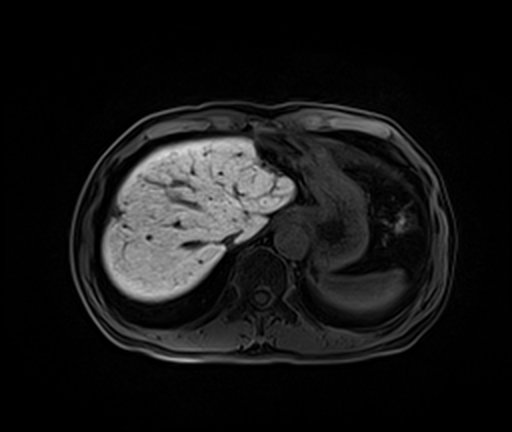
Gd-EOB-DTPA MRI, hepatobiliary phase, before liver resection, axial slice.
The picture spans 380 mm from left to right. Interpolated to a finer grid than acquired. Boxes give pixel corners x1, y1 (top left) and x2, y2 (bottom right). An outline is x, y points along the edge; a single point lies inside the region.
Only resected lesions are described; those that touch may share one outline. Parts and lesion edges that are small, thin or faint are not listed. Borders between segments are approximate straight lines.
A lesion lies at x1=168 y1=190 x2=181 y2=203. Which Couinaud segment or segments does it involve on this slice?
Couinaud segment VIII with extension into Couinaud segment IV.
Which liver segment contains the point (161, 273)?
Couinaud segment VII.
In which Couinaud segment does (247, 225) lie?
Couinaud segment I.
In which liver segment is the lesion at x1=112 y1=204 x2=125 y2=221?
Couinaud segment VIII.
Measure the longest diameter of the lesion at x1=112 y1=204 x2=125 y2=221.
About 12 mm.
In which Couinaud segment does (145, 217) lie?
Couinaud segment VIII.
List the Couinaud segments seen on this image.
Couinaud segments I, II, IV, VII and VIII.